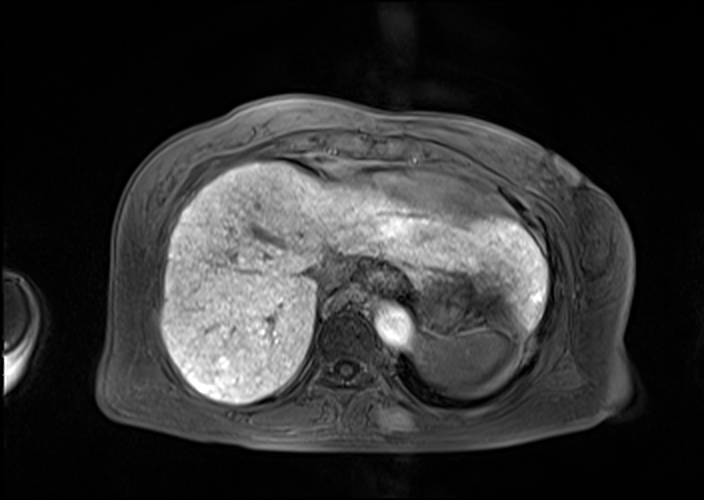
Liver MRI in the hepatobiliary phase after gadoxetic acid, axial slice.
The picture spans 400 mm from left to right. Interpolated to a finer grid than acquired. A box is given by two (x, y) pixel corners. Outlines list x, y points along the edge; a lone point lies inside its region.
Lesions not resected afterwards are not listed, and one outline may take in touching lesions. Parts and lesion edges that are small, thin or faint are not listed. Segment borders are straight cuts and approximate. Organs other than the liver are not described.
{"segment II": "outline (326, 190) (379, 196) (413, 206) (420, 214) (452, 226) (484, 216) (517, 220) (533, 236) (547, 264) (547, 293) (539, 323) (528, 325) (516, 296) (493, 273) (475, 265) (412, 273) (375, 255) (330, 257)", "segment IV": "outline (266, 162) (293, 168) (325, 190) (329, 257) (321, 263) (196, 199) (196, 194) (220, 174)", "segment VII": "outline (298, 274) (313, 274) (315, 278) (315, 321) (289, 379) (251, 399) (214, 399) (196, 391) (180, 377) (164, 339) (162, 312)", "segment VIII": "outline (194, 198) (319, 265) (313, 273) (298, 273) (162, 311) (168, 246) (182, 214)"}